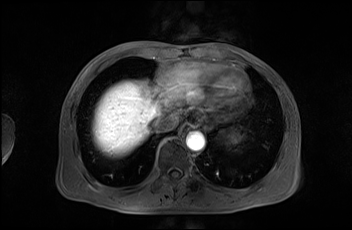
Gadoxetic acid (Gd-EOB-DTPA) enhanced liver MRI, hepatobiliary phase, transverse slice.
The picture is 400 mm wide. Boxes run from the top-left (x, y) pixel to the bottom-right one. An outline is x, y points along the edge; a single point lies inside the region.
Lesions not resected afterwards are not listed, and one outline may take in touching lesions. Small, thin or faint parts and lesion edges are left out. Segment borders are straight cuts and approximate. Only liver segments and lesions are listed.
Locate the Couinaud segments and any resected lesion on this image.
Segment IV (left medial section) lies at outline 128,82 136,82 147,89 152,98 158,104 158,106 160,107 160,114 158,116 153,117 153,116 149,113 149,112 146,109 143,104 133,92 133,91 129,87. Segment VII (right posterior section, superior) lies at outline 145,131 146,131 144,135 134,145 133,145 127,151 127,152 122,155 114,156 113,155 107,154 100,148 97,143 106,142 107,141 110,141 119,138 127,137 128,135 140,133. Segment VIII (right anterior section, superior) lies at outline 119,84 127,84 148,113 152,116 152,119 148,122 146,130 144,131 106,141 96,142 94,137 94,119 97,106 103,94 112,86.